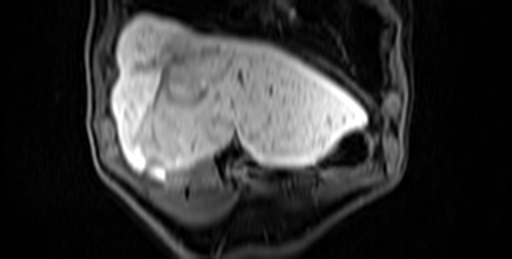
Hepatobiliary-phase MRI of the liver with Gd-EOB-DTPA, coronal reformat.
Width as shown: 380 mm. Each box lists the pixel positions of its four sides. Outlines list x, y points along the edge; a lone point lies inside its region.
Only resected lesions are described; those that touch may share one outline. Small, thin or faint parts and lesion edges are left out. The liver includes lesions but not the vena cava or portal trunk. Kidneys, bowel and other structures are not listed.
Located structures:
- Liver: outline (139, 12) (160, 12) (158, 20) (208, 36) (266, 40) (273, 49) (287, 49) (289, 57) (355, 98) (367, 114) (365, 128) (346, 133) (332, 153) (306, 169) (263, 169) (234, 129) (229, 144) (214, 149) (212, 157) (184, 169) (139, 173) (118, 140) (110, 91) (122, 67) (112, 45) (125, 24) (140, 19)
- Focal liver lesion: outline (176, 57) (189, 57) (191, 63) (190, 64) (179, 64); measuring 12 mm on this slice